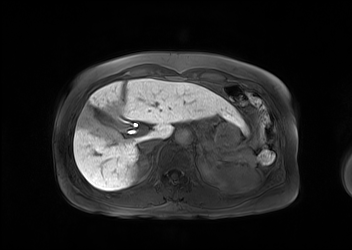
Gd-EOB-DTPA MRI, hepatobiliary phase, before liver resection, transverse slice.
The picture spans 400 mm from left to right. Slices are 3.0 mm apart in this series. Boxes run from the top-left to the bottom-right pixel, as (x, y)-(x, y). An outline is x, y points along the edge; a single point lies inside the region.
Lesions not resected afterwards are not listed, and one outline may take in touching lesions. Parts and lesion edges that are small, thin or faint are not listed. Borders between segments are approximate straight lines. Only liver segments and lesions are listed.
{"segment I": "outline (164, 123) (170, 124) (172, 126) (172, 131) (167, 137) (165, 138) (148, 138) (147, 139) (143, 138) (143, 137) (144, 137) (147, 134) (148, 134) (154, 129) (154, 127) (156, 125) (163, 124)", "segment III": "outline (139, 79) (190, 83) (205, 88) (225, 100) (237, 111) (248, 128) (248, 133) (244, 133) (238, 125) (227, 120) (219, 113) (158, 124) (141, 119) (128, 119) (124, 115) (127, 101) (127, 82)", "segment IV": "outline (113, 83) (120, 84) (120, 92) (117, 101) (104, 107) (92, 104) (90, 99) (91, 96) (97, 90)", "segment V": "outline (86, 107) (92, 113) (93, 119) (116, 131) (124, 140) (133, 140) (135, 142) (134, 146) (74, 153) (73, 141) (76, 125) (80, 114)", "segment VI": "outline (130, 147) (135, 147) (136, 150) (133, 180) (129, 185) (113, 190) (102, 189) (89, 182) (80, 171) (74, 155) (74, 154) (93, 153)"}
This slice passes through no resected lesion.